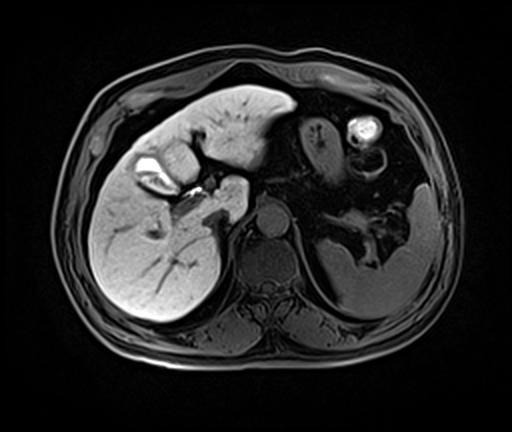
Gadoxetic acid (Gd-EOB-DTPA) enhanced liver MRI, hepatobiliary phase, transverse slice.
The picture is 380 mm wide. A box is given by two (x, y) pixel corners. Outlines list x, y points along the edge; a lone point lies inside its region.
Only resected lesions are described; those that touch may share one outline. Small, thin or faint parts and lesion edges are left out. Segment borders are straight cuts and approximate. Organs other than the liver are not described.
Couinaud segment I lies at (233, 193). Couinaud segment III lies at (230, 118). Couinaud segment IV lies at (170, 140). Couinaud segment VII lies at (164, 279). Couinaud segment VIII lies at (124, 213).
No lesion that was later resected is cut by this slice.